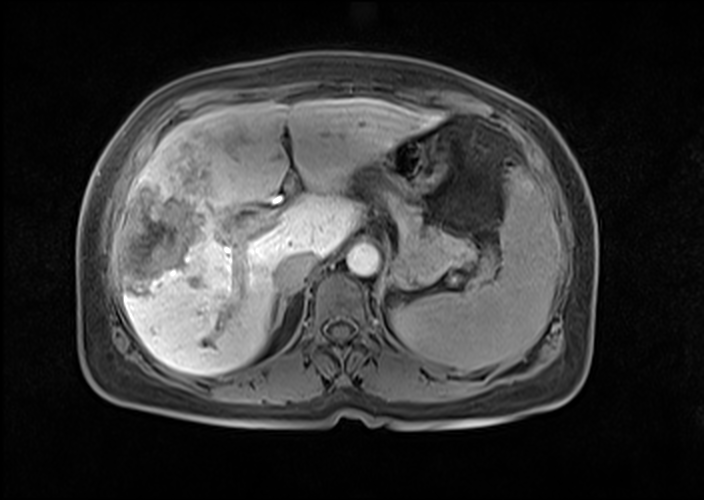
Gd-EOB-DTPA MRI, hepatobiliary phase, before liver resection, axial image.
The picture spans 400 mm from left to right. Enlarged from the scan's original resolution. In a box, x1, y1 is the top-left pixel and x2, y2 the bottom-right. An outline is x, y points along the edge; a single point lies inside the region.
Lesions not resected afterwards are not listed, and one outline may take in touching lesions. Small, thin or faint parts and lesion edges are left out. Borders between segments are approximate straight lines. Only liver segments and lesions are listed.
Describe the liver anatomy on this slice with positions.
Segment I (caudate lobe): x1=274 y1=194 x2=363 y2=257. Segment III (left lateral section, inferior): x1=290 y1=96 x2=447 y2=197. Segment IV (left medial section) occupies outline 258,100 293,104 293,125 281,134 289,167 279,187 267,195 250,195 194,141 186,127 192,118 203,116 216,106. Segment V (right anterior section, inferior): outline 180,126 185,126 193,141 249,194 225,202 237,223 254,238 273,234 279,242 283,257 271,272 271,279 141,289 122,287 112,267 112,248 120,216 136,176 156,155 164,138. Segment VI (right posterior section, inferior) lies at x1=122 y1=280 x2=273 y2=375. The lesion is seen at outline 198,118 218,136 245,128 251,145 238,147 233,159 209,154 213,195 193,206 203,218 199,239 151,299 134,299 120,265 122,218 144,182 176,191 164,152 185,142 188,124, located in segment V, extending into segment IV, longest diameter 116 mm here.